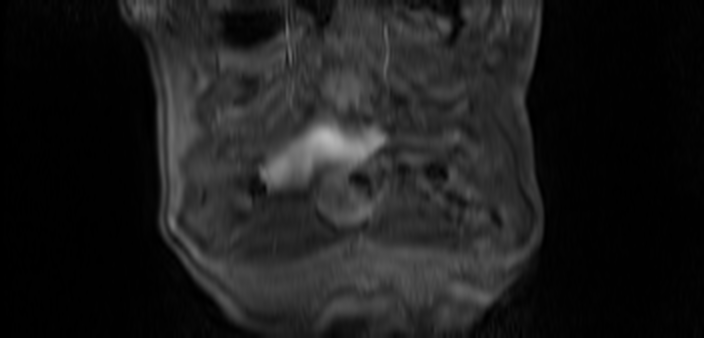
Liver MRI in the hepatobiliary phase after gadoxetic acid, coronal reformat.
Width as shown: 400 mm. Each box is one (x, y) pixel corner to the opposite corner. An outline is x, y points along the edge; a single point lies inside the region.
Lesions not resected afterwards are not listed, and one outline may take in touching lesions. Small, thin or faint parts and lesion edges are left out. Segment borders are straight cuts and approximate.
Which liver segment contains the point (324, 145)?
Segment III.
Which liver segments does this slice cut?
Segment III.